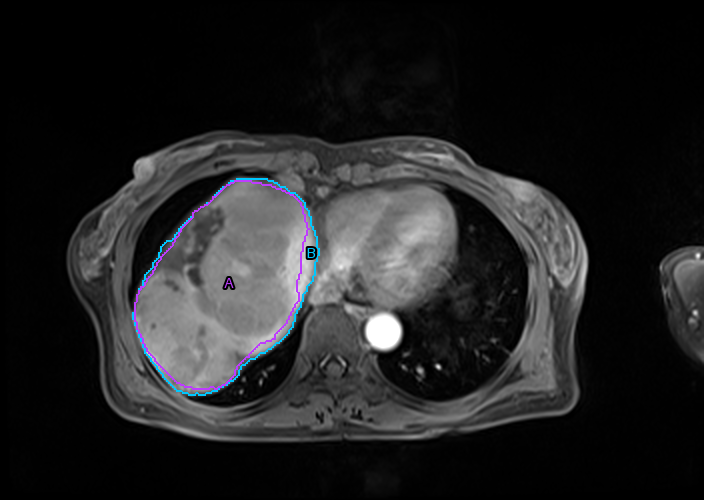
Liver MRI in the hepatobiliary phase after gadoxetic acid, axial image, with regions outlined and lettered.
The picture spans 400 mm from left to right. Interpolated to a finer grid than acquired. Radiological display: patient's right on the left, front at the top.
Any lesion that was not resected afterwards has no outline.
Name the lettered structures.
A: hepatic lesion (later resected)
B: liver